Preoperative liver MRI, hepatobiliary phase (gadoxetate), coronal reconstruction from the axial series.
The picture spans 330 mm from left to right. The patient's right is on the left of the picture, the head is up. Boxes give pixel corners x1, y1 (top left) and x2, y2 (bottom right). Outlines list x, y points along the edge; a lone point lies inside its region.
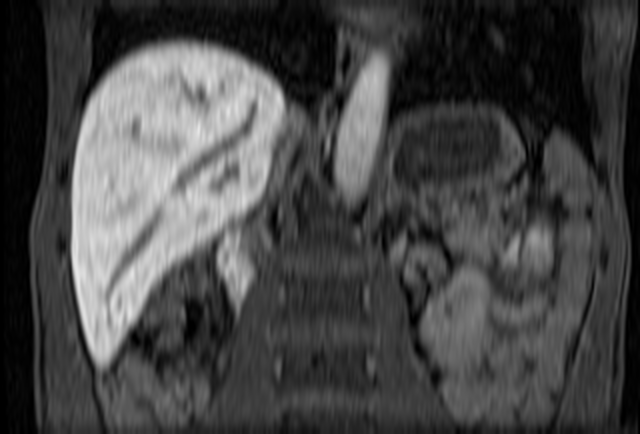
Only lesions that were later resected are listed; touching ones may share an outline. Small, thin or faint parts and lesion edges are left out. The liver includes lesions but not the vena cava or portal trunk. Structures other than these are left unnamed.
The liver occupies outline 153,41 234,47 243,61 278,81 285,127 269,150 261,201 223,223 204,250 171,263 111,364 93,365 72,276 76,137 100,76. Spleen: outline 553,129 562,129 567,140 579,150 587,171 585,181 588,196 565,196 562,189 552,188 544,157 548,154.
No lesion that was later resected is cut by this slice.